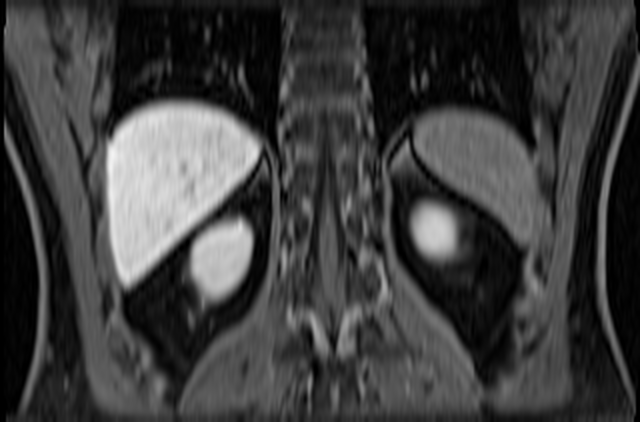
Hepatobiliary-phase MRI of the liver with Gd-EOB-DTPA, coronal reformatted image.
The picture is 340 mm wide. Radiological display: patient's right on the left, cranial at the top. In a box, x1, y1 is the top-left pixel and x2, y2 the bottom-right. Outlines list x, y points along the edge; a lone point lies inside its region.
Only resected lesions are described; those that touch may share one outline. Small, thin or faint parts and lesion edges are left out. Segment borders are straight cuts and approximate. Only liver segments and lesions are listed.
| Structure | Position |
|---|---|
| segment VI (right posterior section, inferior) | x1=108 y1=191 x2=225 y2=283 |
| segment VII (right posterior section, superior) | x1=108 y1=106 x2=257 y2=191 |
No lesion that was later resected is cut by this slice.